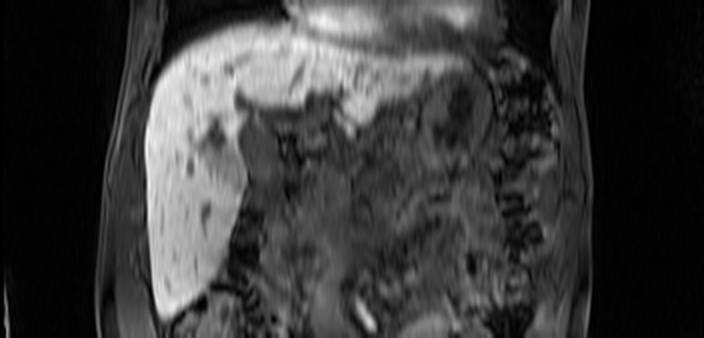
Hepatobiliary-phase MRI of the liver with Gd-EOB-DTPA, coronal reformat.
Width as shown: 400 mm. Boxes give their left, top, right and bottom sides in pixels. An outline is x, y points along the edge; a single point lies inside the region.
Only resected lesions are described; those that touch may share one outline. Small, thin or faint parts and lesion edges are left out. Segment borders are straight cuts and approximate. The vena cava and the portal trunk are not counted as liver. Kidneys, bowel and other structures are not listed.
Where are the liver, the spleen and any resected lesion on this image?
The liver lies at outline (251, 16) (274, 16) (350, 42) (355, 53) (404, 58) (427, 72) (387, 78) (387, 85) (413, 88) (379, 99) (371, 120) (351, 120) (354, 136) (338, 120) (342, 83) (313, 83) (304, 105) (249, 105) (247, 125) (237, 133) (247, 183) (227, 257) (207, 289) (177, 307) (178, 316) (159, 316) (144, 162) (154, 85) (191, 37). The spleen occupies left=540, top=190, right=557, bottom=216. The liver lesion is seen at left=200, top=121, right=227, bottom=152, lying in S5, 20 mm across on this slice, darker than the surrounding parenchyma.